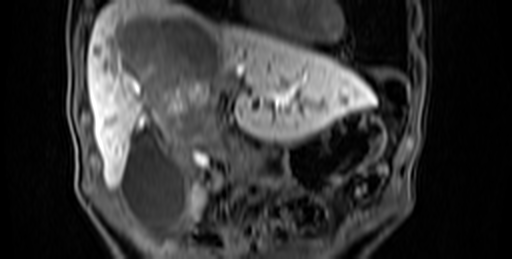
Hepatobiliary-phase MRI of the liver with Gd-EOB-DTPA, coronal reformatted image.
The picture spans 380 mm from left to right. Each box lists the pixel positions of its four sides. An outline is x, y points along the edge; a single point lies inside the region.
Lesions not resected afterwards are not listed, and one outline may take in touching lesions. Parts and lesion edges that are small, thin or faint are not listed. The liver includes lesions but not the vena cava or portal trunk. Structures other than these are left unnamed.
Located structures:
- Liver: outline (108, 0) (177, 0) (224, 28) (274, 32) (353, 69) (379, 99) (310, 137) (257, 137) (238, 128) (234, 116) (244, 78) (223, 76) (221, 136) (193, 150) (192, 169) (170, 164) (159, 133) (132, 133) (119, 184) (111, 185) (88, 95) (86, 51)
- Lesion: outline (137, 16) (196, 16) (203, 31) (219, 41) (223, 75) (213, 118) (219, 132) (197, 138) (201, 144) (193, 146) (187, 159) (192, 165) (162, 148) (162, 126) (152, 120) (162, 110) (148, 104) (116, 63) (116, 29); measuring 119 mm on this slice